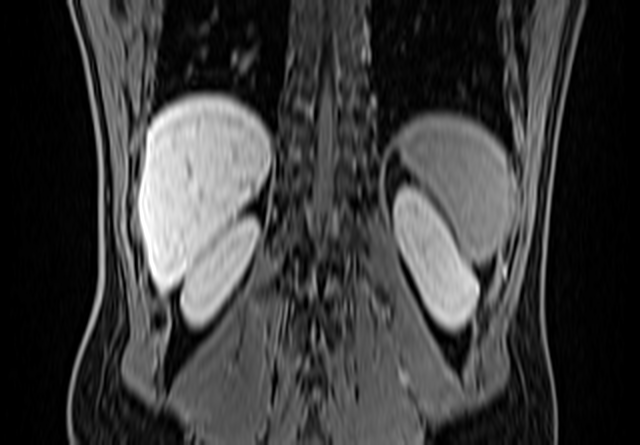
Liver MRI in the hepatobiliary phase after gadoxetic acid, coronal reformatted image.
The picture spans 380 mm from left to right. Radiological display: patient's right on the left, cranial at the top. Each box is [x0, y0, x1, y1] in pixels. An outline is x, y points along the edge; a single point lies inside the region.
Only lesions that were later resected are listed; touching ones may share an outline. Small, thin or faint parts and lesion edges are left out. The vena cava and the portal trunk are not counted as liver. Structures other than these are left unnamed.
The liver lies at outline 195,91 222,91 254,111 269,137 271,165 257,183 255,195 243,201 239,211 195,249 199,256 183,269 181,281 168,292 159,292 146,261 138,211 144,147 156,112 177,96 192,96. Spleen: outline 421,116 460,116 462,121 474,121 481,127 487,145 501,158 505,168 503,221 497,223 501,231 493,233 486,262 475,262 464,251 444,203 402,160 406,155 402,150 404,137.
This slice passes through no resected lesion.